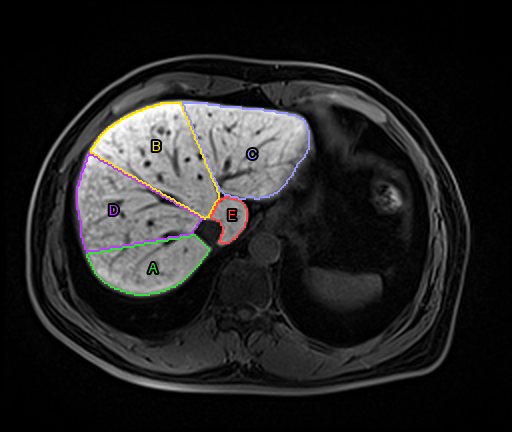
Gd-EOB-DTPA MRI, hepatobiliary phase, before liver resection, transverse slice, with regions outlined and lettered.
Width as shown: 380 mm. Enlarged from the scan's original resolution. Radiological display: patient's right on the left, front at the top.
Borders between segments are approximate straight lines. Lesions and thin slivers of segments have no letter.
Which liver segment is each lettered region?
A: segment 7
B: segment 4
C: segment 2
D: segment 8
E: segment 1